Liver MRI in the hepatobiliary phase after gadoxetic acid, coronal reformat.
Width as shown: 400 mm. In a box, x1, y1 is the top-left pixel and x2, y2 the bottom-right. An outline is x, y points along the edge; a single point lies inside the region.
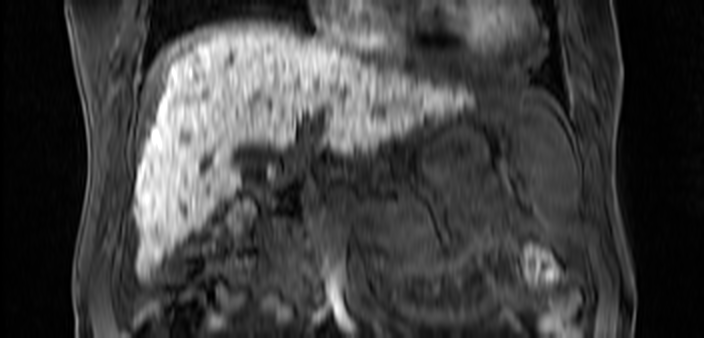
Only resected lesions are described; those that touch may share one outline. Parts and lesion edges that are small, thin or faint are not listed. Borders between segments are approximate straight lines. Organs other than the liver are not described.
{"segment II": "(355, 94)", "segment III": "(340, 139)", "segment IV": "(285, 95)", "segment V": "(177, 189)", "segment VIII": "(200, 108)"}
No lesion that was later resected is cut by this slice.